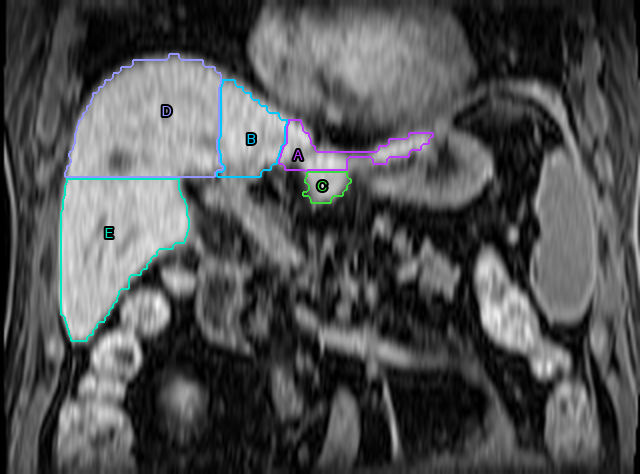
Preoperative liver MRI, hepatobiliary phase (gadoxetate), coronal reformat, with regions outlined and lettered.
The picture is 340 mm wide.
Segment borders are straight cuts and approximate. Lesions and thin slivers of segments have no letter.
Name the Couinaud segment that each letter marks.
A: Couinaud segment II
B: Couinaud segment IV
C: Couinaud segment III
D: Couinaud segment VIII
E: Couinaud segment V